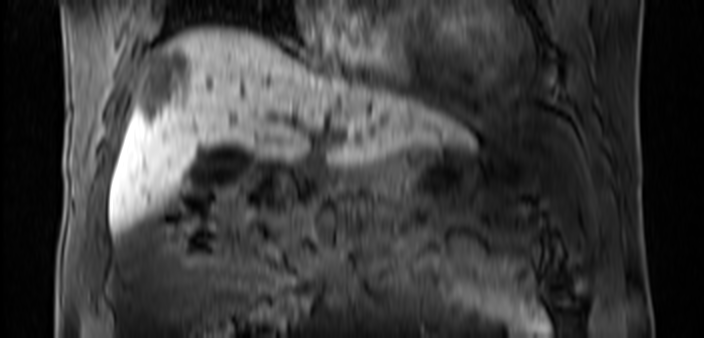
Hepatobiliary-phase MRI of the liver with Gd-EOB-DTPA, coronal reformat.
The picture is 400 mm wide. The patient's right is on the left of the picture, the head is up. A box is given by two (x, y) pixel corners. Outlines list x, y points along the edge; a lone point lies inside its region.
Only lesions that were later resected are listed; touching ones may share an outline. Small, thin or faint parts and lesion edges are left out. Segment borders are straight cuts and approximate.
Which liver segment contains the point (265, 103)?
Segment IV (left medial section).
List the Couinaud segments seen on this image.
Segments II, III, IV, V and VIII.
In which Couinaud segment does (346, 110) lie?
Segment II (left lateral section, superior).
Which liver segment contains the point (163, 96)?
Segment VIII (right anterior section, superior).
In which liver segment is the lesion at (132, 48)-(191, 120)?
Segment VIII.
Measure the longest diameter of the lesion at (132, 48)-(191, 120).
About 48 mm.